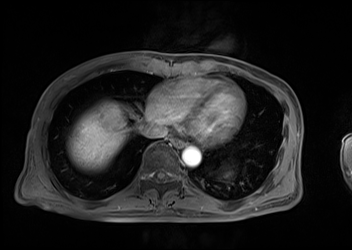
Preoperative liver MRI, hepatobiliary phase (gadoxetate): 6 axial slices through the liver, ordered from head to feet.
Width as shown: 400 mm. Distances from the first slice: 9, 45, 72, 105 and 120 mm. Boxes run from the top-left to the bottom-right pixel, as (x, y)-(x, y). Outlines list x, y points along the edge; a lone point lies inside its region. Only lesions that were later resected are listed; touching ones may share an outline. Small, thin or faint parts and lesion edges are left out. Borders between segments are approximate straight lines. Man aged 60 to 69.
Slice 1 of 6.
Seen here: segments 4, 7 and 8. Focal liver lesion at (102, 109)-(128, 131), in segment 8, measuring 32 mm on this slice.
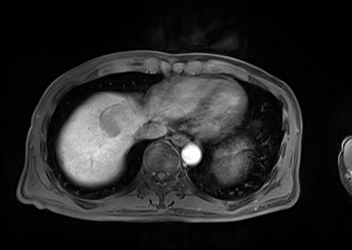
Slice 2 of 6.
Seen here: segments 4, 7 and 8. Focal liver lesion at (99, 104)-(130, 137), located in segment 8, partly also segment 4, longest diameter 40 mm here.
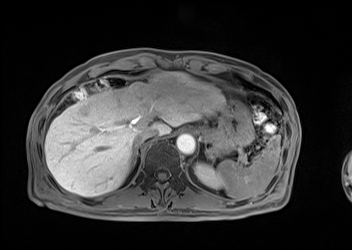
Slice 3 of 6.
Seen here: segments 1, 2, 4, 7 and 8.
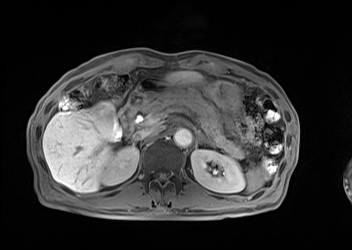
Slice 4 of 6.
Seen here: segments 3, 5 and 6.
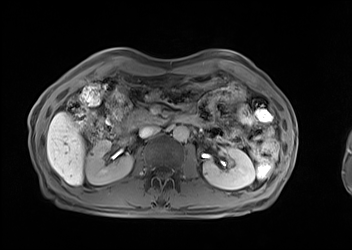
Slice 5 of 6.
Seen here: segments 5 and 6.
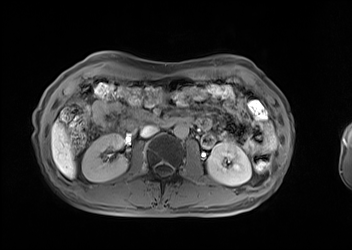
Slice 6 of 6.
Seen here: the liver.
Summary: focal liver lesion in segment 8, extending into segment 4, up to 40 mm across; later resected. Pathology result on record: hepatocellular carcinoma. Pathology of the surrounding liver: fibrosis or cirrhosis.